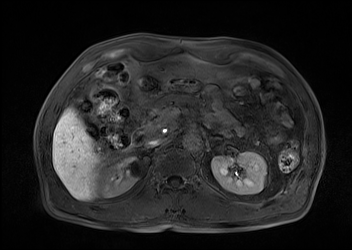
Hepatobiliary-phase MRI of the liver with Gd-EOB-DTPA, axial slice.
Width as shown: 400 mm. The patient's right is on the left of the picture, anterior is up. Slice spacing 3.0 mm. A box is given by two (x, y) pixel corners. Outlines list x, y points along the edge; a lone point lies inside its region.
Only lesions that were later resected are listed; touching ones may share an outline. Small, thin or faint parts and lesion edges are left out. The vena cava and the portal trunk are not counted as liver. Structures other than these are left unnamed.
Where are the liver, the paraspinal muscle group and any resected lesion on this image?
The liver is seen at outline (66, 112) (71, 112) (83, 126) (85, 133) (90, 139) (91, 152) (96, 159) (94, 165) (95, 178) (93, 193) (91, 197) (87, 199) (77, 198) (69, 191) (58, 175) (53, 163) (53, 138) (55, 129). The right paraspinal muscle group lies at (147, 206). Left paraspinal muscle group: (203, 207).